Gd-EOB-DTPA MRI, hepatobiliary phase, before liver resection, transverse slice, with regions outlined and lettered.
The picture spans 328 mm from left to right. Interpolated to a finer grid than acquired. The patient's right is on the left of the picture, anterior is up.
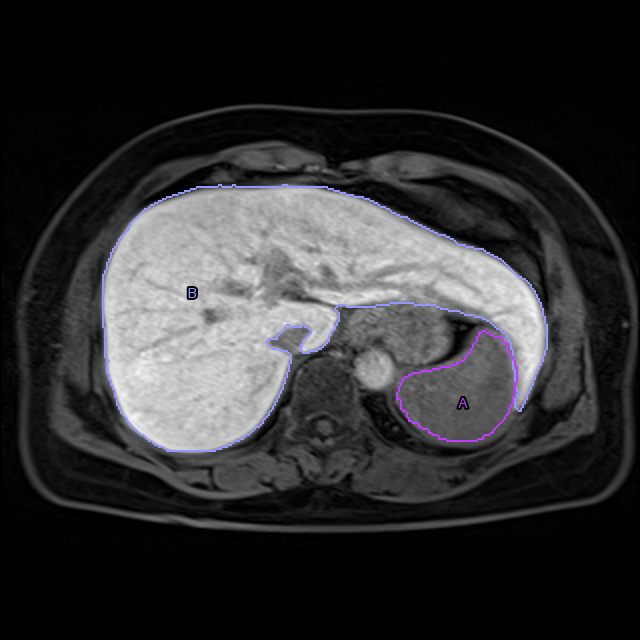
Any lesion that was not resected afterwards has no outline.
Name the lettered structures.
A: spleen
B: liver